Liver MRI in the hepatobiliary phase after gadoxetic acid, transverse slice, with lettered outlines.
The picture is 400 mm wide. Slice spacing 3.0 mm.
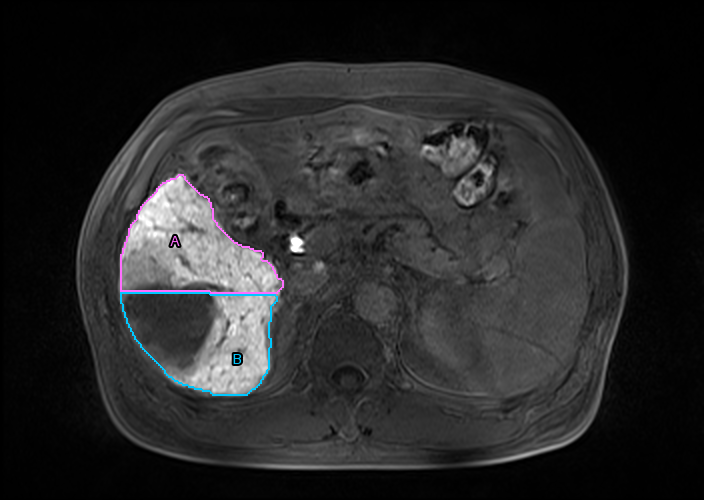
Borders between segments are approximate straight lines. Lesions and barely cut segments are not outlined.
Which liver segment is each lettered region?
A: segment V
B: segment VI